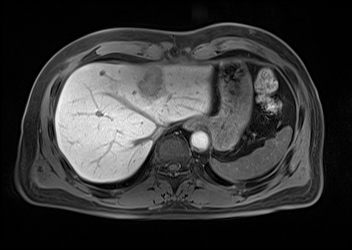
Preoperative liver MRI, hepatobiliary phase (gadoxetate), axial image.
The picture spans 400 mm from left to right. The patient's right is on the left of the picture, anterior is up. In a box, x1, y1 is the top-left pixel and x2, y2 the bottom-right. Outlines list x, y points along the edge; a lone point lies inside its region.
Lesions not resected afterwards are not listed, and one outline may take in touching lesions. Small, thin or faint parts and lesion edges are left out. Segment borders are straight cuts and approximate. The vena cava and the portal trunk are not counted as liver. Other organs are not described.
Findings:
- Liver: outline 90,63 128,64 139,68 166,64 211,65 211,73 206,79 211,94 209,110 202,114 190,116 184,119 158,124 150,136 149,140 151,142 151,146 148,153 142,163 130,175 113,181 88,180 75,170 58,146 55,131 55,111 66,80 75,70
- Spleen: outline 285,128 291,130 291,135 284,152 275,165 263,173 252,175 251,177 237,177 236,175 222,173 214,164 215,161 221,164 230,164 250,157 256,151 267,145
- Liver lesion: outline 152,66 157,67 160,70 162,86 157,94 148,96 140,90 138,83 144,76 145,71; located in segments II and IV; 36 mm across on this slice; hypointense to the surrounding liver